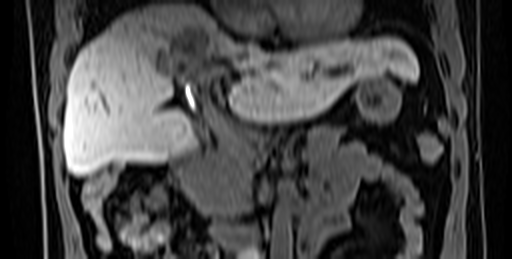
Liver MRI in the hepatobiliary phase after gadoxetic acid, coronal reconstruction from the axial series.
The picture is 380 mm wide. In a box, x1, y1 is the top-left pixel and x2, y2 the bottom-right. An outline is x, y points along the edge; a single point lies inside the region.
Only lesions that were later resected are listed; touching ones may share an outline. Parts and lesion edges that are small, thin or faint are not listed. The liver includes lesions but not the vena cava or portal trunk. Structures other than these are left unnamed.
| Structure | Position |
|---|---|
| liver | outline 143,4 192,4 235,45 265,53 398,36 417,57 419,79 351,76 319,116 258,124 232,116 226,98 240,78 206,68 210,80 173,80 163,106 187,118 200,145 158,161 105,161 92,173 73,173 62,130 76,53 |
| lesion | outline 183,28 204,28 209,37 207,55 201,61 197,75 187,78 188,84 179,84 174,76 157,72 154,63 158,49 168,43 166,37; 48 mm across on this slice; darker than the surrounding parenchyma |